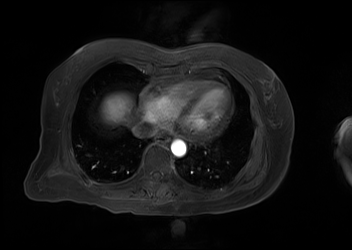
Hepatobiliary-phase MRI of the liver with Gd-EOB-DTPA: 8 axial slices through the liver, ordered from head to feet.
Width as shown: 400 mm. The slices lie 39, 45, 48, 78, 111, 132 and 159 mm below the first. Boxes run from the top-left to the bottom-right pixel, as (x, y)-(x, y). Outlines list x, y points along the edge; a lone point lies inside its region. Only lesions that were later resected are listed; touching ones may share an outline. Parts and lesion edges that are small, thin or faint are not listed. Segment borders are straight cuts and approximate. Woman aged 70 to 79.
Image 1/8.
Seen here: S4 and S8.
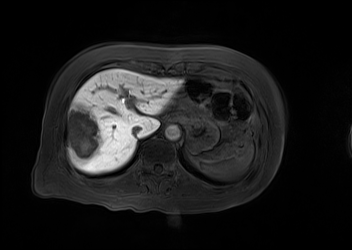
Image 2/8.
Seen here: the liver. Lesion at (68, 110)-(100, 158), measuring 58 mm on this slice, darker than the surrounding parenchyma.
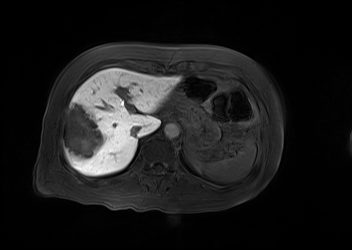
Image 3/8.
Seen here: the liver. Lesion at (63, 105)-(104, 158), measuring 63 mm on this slice, hypointense to the surrounding liver.
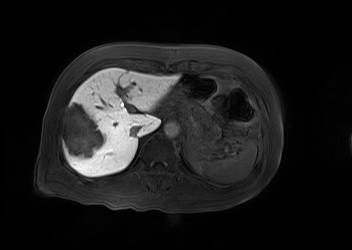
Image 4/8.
Seen here: the liver. Lesion at (63, 102)-(105, 157), measuring 66 mm on this slice, hypointense relative to the liver.
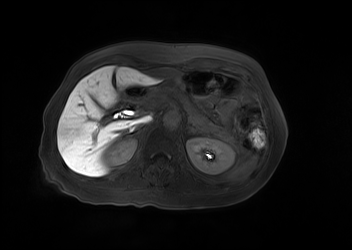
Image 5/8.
Seen here: the liver.
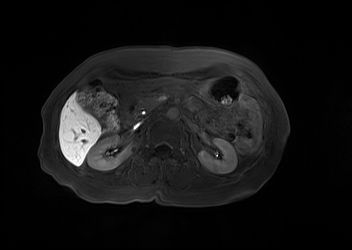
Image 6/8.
Seen here: the liver.
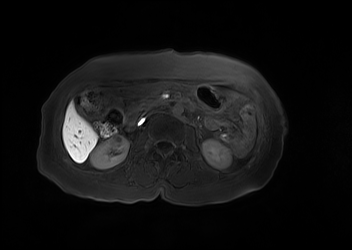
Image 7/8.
Seen here: the liver.
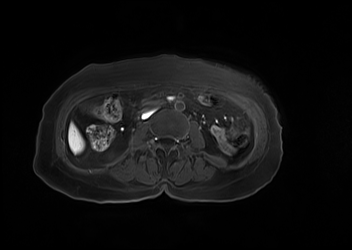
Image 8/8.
Seen here: the liver.
Summary: lesion, up to 66 mm across; later resected. Pathology result on record: hepatic metastasis.